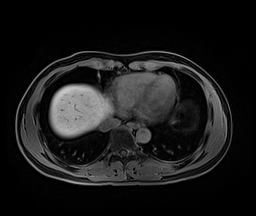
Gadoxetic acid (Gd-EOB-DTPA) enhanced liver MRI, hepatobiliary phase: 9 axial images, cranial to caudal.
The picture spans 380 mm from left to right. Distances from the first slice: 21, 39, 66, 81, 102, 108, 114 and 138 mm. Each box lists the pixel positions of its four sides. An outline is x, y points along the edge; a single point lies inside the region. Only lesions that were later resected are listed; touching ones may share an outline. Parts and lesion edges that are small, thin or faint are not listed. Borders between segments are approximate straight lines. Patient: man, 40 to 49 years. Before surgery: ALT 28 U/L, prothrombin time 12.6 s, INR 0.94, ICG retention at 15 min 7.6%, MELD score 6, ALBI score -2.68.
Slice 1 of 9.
Seen here: segments 4, 7 and 8.
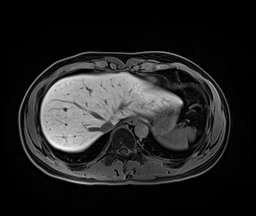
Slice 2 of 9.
Seen here: segments 1, 2, 4, 7 and 8.
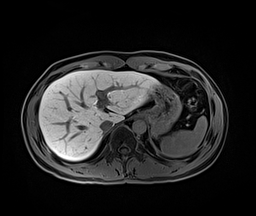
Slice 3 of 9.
Seen here: segments 1, 3, 4, 7 and 8.
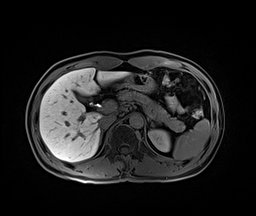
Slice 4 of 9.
Seen here: segments 3, 4, 5 and 6.
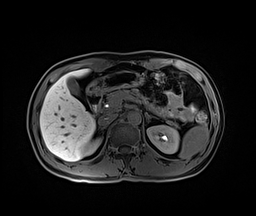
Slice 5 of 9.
Seen here: segments 4, 5 and 6.
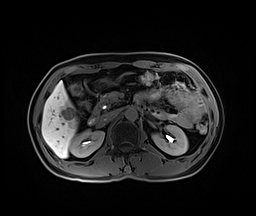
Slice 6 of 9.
Seen here: segments 5 and 6. Hepatic lesion at left=61, top=107, right=74, bottom=119, located in segment 5, longest diameter 21 mm here, hypointense relative to the liver.
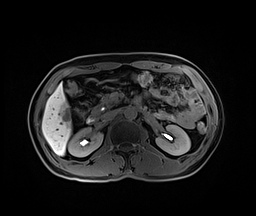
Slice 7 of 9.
Seen here: segments 5 and 6. Hepatic lesion at left=62, top=108, right=71, bottom=121, lying in segment 5, 21 mm across on this slice, hypointense to the surrounding liver.
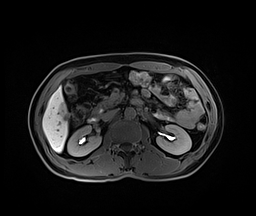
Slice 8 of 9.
Seen here: segments 5 and 6. Hepatic lesion at left=64, top=113, right=69, bottom=120, lying in segment 5, longest diameter 12 mm here, hypointense to the surrounding liver.
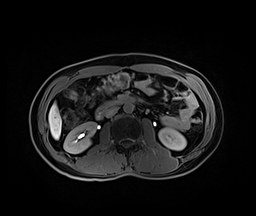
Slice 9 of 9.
Seen here: the liver.
Impression: hepatic lesion in segment 5, up to 21 mm across; later resected. Pathology after resection: intrahepatic cholangiocarcinoma.
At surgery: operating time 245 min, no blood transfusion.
Outcome: no grade B/C post-hepatectomy liver failure.